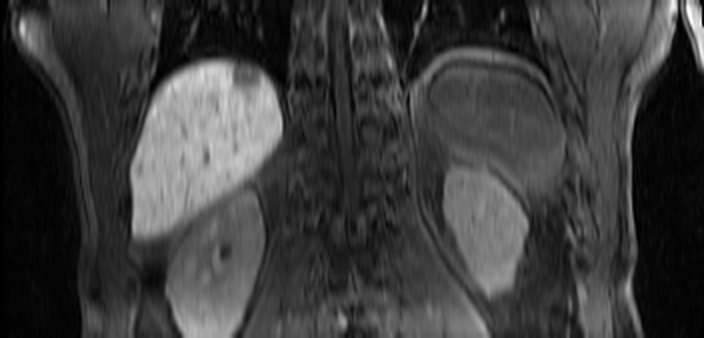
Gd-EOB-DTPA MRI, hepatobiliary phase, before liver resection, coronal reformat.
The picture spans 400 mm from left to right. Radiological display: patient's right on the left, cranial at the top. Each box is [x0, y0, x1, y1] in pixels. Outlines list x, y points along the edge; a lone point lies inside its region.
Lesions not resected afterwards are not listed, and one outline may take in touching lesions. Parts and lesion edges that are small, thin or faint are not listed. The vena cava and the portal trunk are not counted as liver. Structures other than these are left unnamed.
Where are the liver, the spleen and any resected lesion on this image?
The liver is seen at [132, 58, 281, 242]. The spleen is seen at [432, 69, 565, 194]. The lesion lies at [232, 63, 261, 94], longest diameter 20 mm here, hypointense relative to the liver.